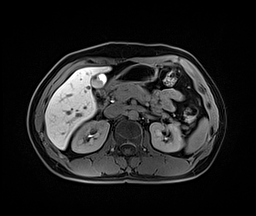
Gadoxetic acid (Gd-EOB-DTPA) enhanced liver MRI, hepatobiliary phase, axial slice.
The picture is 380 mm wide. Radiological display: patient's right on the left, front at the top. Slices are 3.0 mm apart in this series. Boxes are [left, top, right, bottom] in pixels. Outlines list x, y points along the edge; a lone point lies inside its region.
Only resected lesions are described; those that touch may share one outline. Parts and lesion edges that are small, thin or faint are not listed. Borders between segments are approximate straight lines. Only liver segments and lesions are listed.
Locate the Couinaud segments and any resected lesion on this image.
Couinaud segment IV is seen at outline 91,67 109,67 110,68 109,69 109,70 107,70 106,71 100,71 99,72 97,72 96,73 93,74 89,68. Couinaud segment V: outline 83,68 88,68 92,74 89,79 88,88 90,89 93,97 95,103 95,109 66,111 47,108 54,93 76,71. Couinaud segment VI occupies outline 47,109 66,112 94,111 94,112 91,116 83,120 71,132 65,147 63,149 61,149 56,146 48,136 45,120 45,114.
No lesion that was later resected is cut by this slice.